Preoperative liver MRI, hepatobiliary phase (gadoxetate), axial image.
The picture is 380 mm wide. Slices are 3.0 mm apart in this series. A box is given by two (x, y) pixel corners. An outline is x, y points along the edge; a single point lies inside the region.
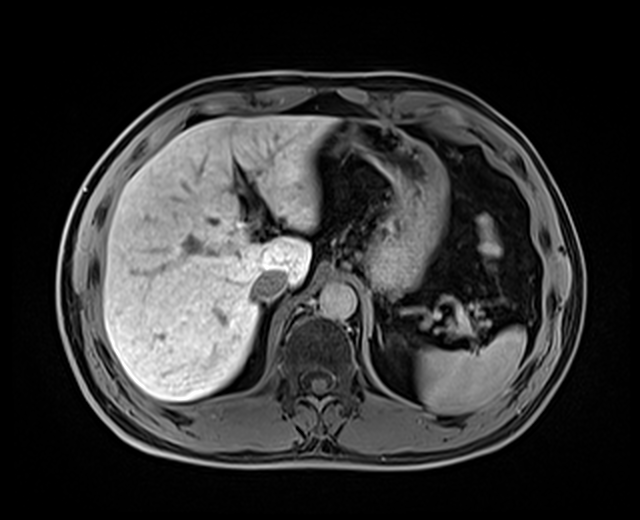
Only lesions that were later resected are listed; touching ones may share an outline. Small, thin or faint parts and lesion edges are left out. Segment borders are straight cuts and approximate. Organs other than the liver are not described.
Segment I (caudate lobe): outline (278, 236) (297, 236) (311, 248) (307, 273) (297, 285) (292, 285) (281, 271) (260, 273) (252, 257) (252, 244) (263, 244). Segment III (left lateral section, inferior) is seen at outline (258, 116) (327, 116) (333, 120) (315, 142) (309, 156) (315, 209) (313, 223) (305, 229) (292, 227) (285, 217) (268, 205) (256, 180) (240, 161) (236, 118). Segment IV (left medial section) occupies outline (216, 118) (235, 118) (241, 165) (233, 162) (231, 193) (239, 204) (241, 231) (247, 243) (142, 169) (178, 134). Segment VII (right posterior section, superior): outline (240, 292) (249, 292) (249, 301) (257, 308) (255, 325) (239, 367) (229, 379) (207, 393) (189, 399) (156, 397) (130, 377) (112, 347) (106, 329) (106, 322) (110, 320). Segment VIII (right anterior section, superior) lies at outline (140, 170) (251, 246) (251, 257) (259, 275) (249, 291) (109, 321) (104, 319) (108, 234) (120, 196) (126, 184). The hepatic lesion lies at outline (290, 180) (305, 180) (315, 192) (315, 201) (307, 209) (282, 215) (274, 209) (266, 190) (274, 182), located in segment III, measuring 30 mm on this slice.